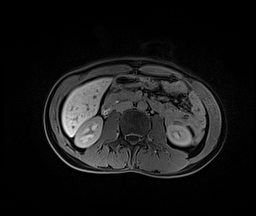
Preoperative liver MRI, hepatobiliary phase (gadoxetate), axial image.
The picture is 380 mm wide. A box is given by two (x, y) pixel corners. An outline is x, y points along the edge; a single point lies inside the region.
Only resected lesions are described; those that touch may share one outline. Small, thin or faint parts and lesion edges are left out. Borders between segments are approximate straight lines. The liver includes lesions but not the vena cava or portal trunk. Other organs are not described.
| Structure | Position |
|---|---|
| liver | outline (99, 79) (109, 79) (110, 80) (100, 97) (96, 112) (84, 120) (77, 128) (73, 135) (70, 136) (66, 132) (62, 122) (62, 113) (66, 100) (70, 94) (77, 88) |
| right back muscle group (paraspinal) | outline (100, 143) (102, 144) (95, 151) (97, 154) (104, 145) (108, 147) (109, 154) (115, 148) (126, 149) (126, 164) (123, 167) (114, 167) (109, 164) (98, 166) (89, 163) (83, 156) (84, 153) |
| left back muscle group (paraspinal) | outline (142, 150) (149, 150) (157, 153) (162, 152) (169, 156) (180, 156) (185, 159) (187, 162) (182, 167) (173, 171) (166, 172) (158, 170) (146, 170) (141, 168) (138, 165) (137, 161) (138, 155) |
This slice passes through no resected lesion.